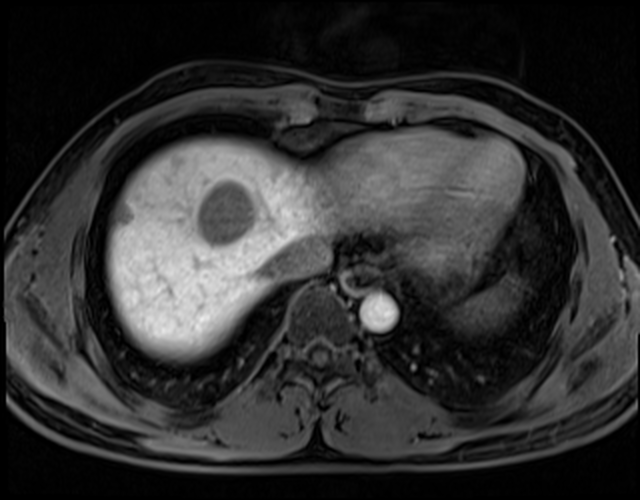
Gadoxetic acid (Gd-EOB-DTPA) enhanced liver MRI, hepatobiliary phase, transverse slice.
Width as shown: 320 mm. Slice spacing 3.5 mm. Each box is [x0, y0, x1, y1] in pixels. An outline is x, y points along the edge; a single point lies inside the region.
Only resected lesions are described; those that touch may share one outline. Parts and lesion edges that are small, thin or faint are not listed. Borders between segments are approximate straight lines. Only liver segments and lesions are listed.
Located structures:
- Segment 4: (275, 189)
- Segment 7: (178, 314)
- Segment 8: (184, 215)
- Focal liver lesion 1: [112, 204, 133, 225]; located in segment 8; longest diameter 12 mm here; hypointense to the surrounding liver
- Focal liver lesion 2: [196, 178, 257, 247]; in segment 8; 36 mm across on this slice; darker than the surrounding parenchyma